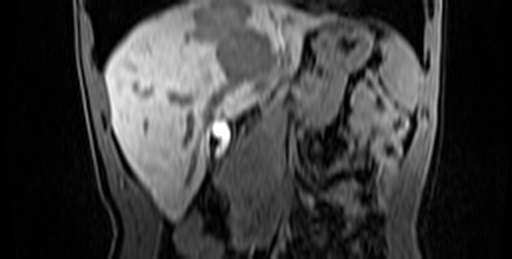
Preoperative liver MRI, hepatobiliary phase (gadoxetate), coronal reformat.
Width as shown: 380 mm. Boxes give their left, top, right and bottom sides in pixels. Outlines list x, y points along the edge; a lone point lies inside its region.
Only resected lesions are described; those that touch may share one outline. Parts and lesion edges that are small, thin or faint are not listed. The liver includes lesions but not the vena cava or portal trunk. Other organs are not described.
Liver: outline (188, 0) (263, 0) (265, 4) (273, 0) (296, 8) (306, 20) (329, 23) (307, 27) (295, 67) (253, 96) (239, 112) (220, 112) (222, 88) (211, 94) (203, 122) (207, 138) (203, 176) (183, 213) (169, 218) (132, 168) (114, 132) (106, 65) (137, 24). The spleen occupies outline (381, 40) (406, 40) (413, 55) (417, 57) (421, 75) (415, 108) (402, 108) (400, 104) (396, 104) (396, 98) (384, 83) (382, 65) (386, 63) (386, 57) (380, 51). Liver lesion: outline (208, 0) (245, 0) (249, 5) (247, 23) (269, 37) (275, 57) (269, 67) (281, 74) (267, 76) (271, 83) (266, 88) (255, 88) (252, 80) (227, 84) (216, 59) (218, 41) (196, 39) (192, 9) (208, 8), 82 mm across on this slice, darker than the surrounding parenchyma.